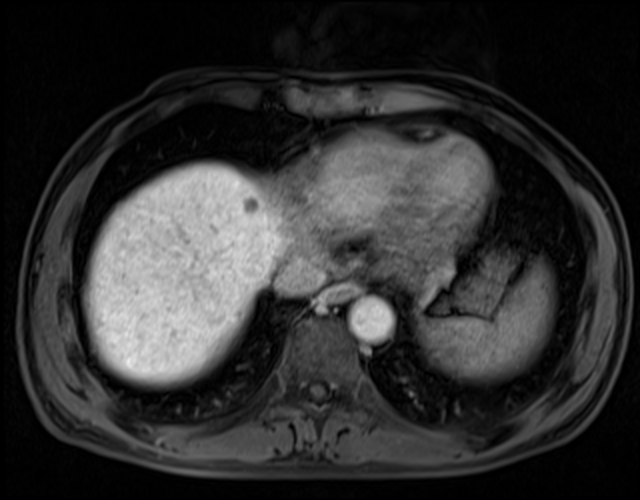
Gd-EOB-DTPA MRI, hepatobiliary phase, before liver resection, transverse slice.
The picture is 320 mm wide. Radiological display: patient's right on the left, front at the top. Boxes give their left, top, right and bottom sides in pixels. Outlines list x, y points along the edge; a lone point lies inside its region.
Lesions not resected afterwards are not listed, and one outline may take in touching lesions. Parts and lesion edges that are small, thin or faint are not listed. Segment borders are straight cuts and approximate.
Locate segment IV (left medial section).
Outline (192, 162) (227, 164) (261, 180) (271, 190) (277, 200) (285, 246) (275, 269) (126, 195) (158, 172).
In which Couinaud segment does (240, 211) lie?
Segment IV (left medial section).
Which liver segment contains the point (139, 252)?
Segment VIII (right anterior section, superior).
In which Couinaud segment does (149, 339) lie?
Segment VII (right posterior section, superior).
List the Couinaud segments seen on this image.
Segments IV, VII and VIII.